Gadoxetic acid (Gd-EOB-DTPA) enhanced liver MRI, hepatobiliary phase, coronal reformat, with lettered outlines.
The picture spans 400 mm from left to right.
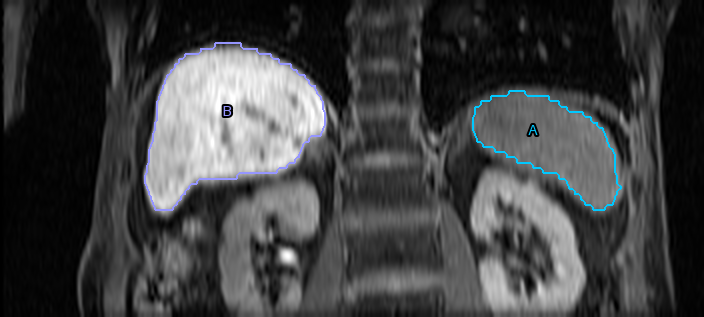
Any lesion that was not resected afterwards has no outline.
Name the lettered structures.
A: spleen
B: liver